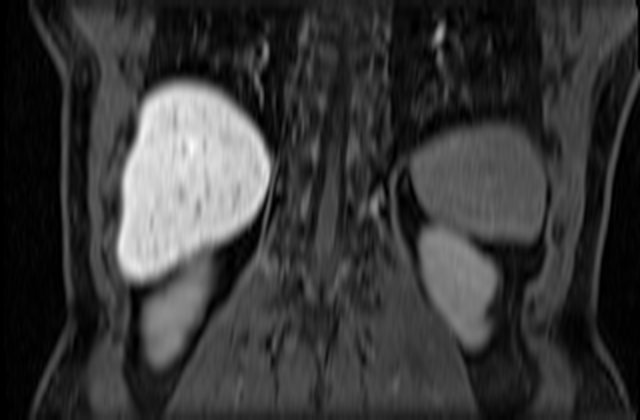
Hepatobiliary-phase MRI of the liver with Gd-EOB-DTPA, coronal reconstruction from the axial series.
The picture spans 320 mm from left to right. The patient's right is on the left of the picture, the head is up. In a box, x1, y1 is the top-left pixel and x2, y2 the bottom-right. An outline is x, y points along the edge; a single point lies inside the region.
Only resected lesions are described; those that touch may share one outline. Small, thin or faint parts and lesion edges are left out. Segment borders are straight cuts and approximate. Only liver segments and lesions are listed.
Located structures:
- Segment 6: x1=116 y1=146 x2=271 y2=279
- Segment 7: x1=130 y1=84 x2=263 y2=146
No resected lesion lies on this slice.